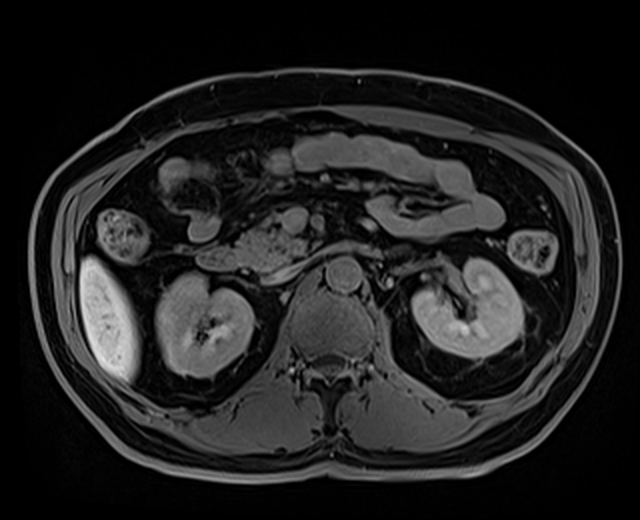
Gadoxetic acid (Gd-EOB-DTPA) enhanced liver MRI, hepatobiliary phase, axial slice.
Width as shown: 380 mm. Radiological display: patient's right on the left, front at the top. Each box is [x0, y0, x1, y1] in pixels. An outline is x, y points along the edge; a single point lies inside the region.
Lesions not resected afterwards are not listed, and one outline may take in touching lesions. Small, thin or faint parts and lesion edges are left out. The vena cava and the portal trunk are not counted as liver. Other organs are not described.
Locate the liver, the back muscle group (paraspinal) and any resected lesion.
The liver occupies [80, 260, 135, 377]. Right back muscle group (paraspinal): [190, 382, 323, 453]. Left back muscle group (paraspinal): [338, 380, 471, 451].
No resected lesion lies on this slice.